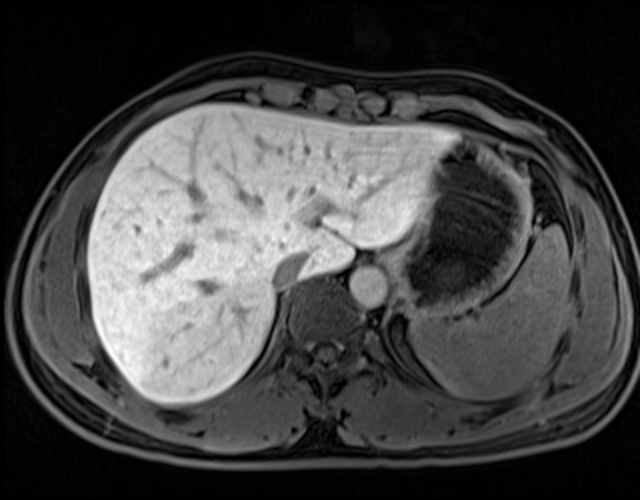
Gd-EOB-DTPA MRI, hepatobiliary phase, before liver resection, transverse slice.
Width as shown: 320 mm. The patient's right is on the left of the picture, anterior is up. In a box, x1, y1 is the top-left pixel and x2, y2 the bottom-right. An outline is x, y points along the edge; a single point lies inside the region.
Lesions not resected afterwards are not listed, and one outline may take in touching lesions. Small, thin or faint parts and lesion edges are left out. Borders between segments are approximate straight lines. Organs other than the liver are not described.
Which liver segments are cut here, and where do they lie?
Segment I lies at outline 306,226 323,226 347,240 355,248 351,261 341,269 300,279 304,256 290,253 288,244. Segment II lies at outline 334,124 427,124 455,134 453,143 433,166 427,207 397,239 375,247 354,247 335,231 320,225. Segment IV occupies outline 202,104 241,104 333,122 323,209 315,225 306,225 288,237 240,187 180,113. Segment VII is seen at outline 258,278 271,278 273,288 273,315 259,351 231,385 197,401 168,403 140,393 110,357 92,313 92,286. Segment VIII lies at outline 176,114 181,114 239,187 289,238 289,255 279,262 273,277 90,287 88,240 104,186 128,148 152,126.